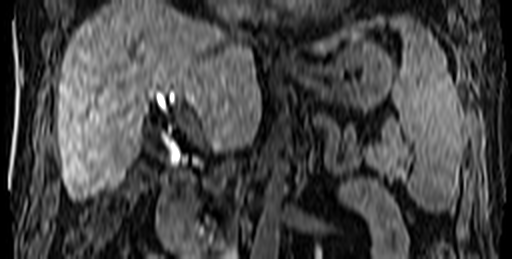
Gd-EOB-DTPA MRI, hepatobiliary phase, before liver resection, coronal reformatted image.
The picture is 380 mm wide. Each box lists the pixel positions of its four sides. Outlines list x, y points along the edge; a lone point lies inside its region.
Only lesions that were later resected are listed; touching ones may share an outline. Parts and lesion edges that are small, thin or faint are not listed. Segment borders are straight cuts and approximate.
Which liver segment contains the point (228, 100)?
S1.
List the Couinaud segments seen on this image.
S1, S2, S4, S5 and S8.
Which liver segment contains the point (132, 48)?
S8.
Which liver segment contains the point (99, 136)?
S5.